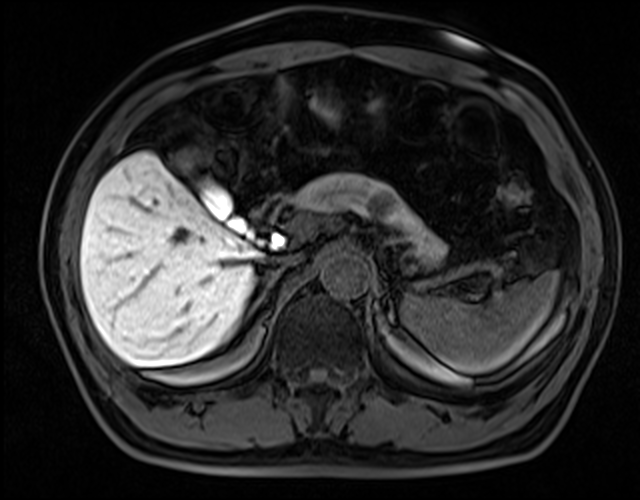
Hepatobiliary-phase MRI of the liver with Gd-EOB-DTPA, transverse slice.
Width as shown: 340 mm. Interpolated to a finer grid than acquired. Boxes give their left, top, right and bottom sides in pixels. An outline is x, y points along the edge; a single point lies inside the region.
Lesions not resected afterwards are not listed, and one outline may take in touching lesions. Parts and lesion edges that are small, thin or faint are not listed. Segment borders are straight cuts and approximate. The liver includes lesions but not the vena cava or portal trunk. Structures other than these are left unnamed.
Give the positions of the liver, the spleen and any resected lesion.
Liver: outline (140, 152) (153, 152) (218, 224) (261, 252) (259, 257) (247, 258) (255, 272) (255, 287) (247, 311) (231, 335) (195, 359) (157, 369) (136, 369) (106, 345) (90, 319) (80, 275) (82, 228) (90, 198) (98, 182) (116, 164). The spleen is seen at outline (552, 270) (557, 272) (557, 293) (549, 313) (519, 349) (489, 369) (468, 371) (454, 365) (402, 323) (402, 302) (408, 294) (422, 300) (485, 306) (486, 302) (499, 300) (516, 288) (533, 284) (536, 278).
No lesion that was later resected is cut by this slice.